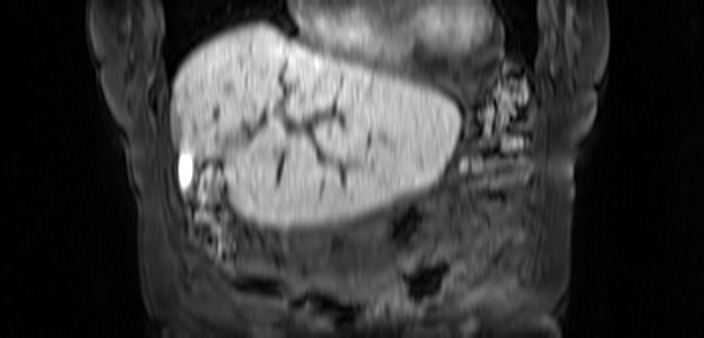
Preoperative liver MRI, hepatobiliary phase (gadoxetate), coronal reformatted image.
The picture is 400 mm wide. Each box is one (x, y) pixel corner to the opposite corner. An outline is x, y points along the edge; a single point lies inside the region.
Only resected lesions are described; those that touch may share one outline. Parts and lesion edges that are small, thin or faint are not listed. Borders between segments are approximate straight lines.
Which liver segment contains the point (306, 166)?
Segment III.
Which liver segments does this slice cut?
Segments II, III and IV.
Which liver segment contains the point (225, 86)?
Segment IV.
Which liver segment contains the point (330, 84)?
Segment II.